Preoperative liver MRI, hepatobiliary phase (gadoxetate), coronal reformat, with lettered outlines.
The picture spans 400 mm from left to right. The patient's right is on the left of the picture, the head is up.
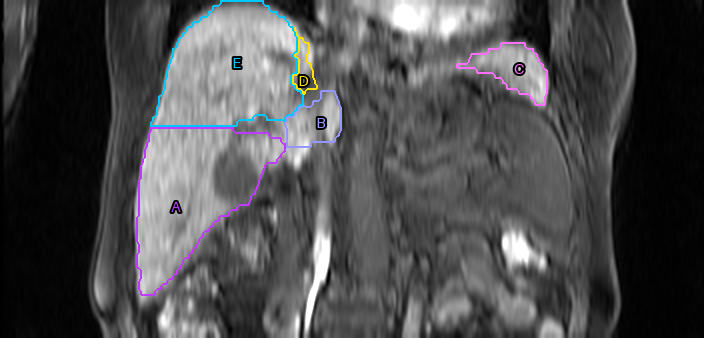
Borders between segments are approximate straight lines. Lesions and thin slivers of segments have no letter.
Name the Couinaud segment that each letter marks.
A: S5
B: S1
C: S2
D: S7
E: S8